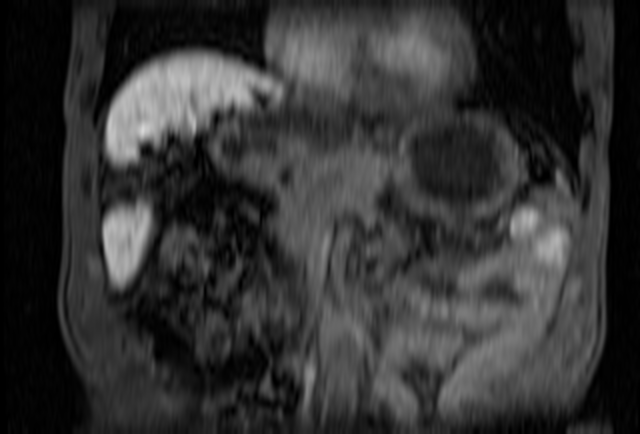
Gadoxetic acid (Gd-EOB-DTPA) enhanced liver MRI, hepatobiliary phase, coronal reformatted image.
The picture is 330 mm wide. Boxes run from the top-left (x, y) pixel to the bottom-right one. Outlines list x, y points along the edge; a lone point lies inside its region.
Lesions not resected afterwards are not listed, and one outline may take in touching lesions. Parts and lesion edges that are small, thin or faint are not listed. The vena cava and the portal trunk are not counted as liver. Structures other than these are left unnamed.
Liver: outline 179,47 212,47 215,54 230,54 233,61 246,61 249,68 272,75 285,93 257,94 256,107 229,107 226,114 211,114 209,127 201,128 198,135 167,135 168,148 145,141 136,162 105,162 100,144 106,116 130,69 152,61 155,54 176,54 and outline 113,203 124,203 127,210 132,210 135,203 150,203 155,225 143,252 141,276 133,277 124,291 115,291 106,269 102,225 104,211 110,210.
No resected lesion lies on this slice.